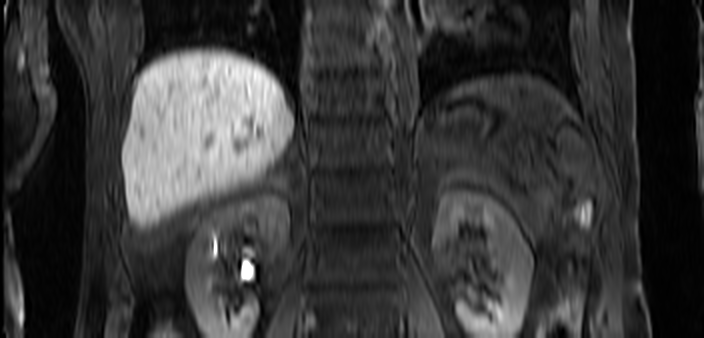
Gd-EOB-DTPA MRI, hepatobiliary phase, before liver resection, coronal reconstruction from the axial series.
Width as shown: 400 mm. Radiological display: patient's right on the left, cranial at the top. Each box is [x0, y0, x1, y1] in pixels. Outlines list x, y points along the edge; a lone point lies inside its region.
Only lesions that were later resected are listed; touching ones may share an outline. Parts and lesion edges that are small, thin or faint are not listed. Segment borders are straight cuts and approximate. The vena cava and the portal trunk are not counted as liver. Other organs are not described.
The liver occupies outline 190,48 219,48 221,53 258,63 270,74 293,117 289,141 252,184 231,189 218,200 181,205 170,216 143,226 130,215 122,167 132,101 151,63 165,53 188,53. The spleen lies at outline 561,127 573,128 581,141 585,143 585,146 581,147 579,151 584,158 591,159 590,163 568,162 568,154 564,151 568,143 562,135.
No lesion that was later resected is cut by this slice.